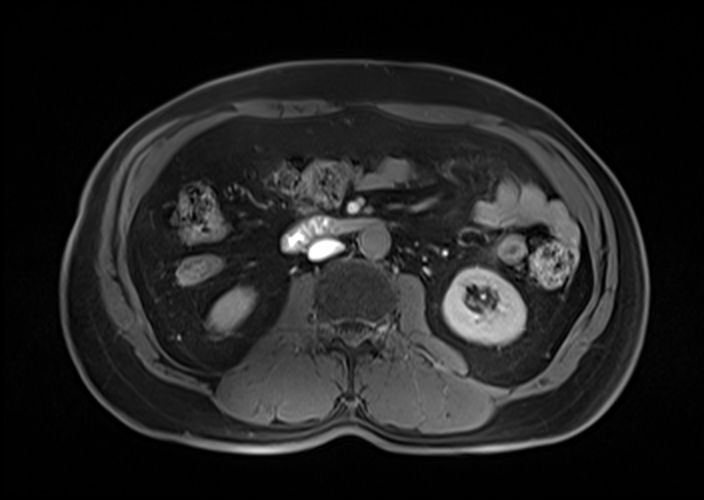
Gd-EOB-DTPA MRI, hepatobiliary phase, before liver resection, axial image.
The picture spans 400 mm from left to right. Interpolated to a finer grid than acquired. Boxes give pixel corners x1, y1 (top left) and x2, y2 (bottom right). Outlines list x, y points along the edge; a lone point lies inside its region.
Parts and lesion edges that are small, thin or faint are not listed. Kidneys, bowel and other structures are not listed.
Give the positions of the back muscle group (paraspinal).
The right back muscle group (paraspinal) lies at x1=216 y1=338 x2=341 y2=423. The left back muscle group (paraspinal) is seen at x1=358 y1=352 x2=487 y2=433.